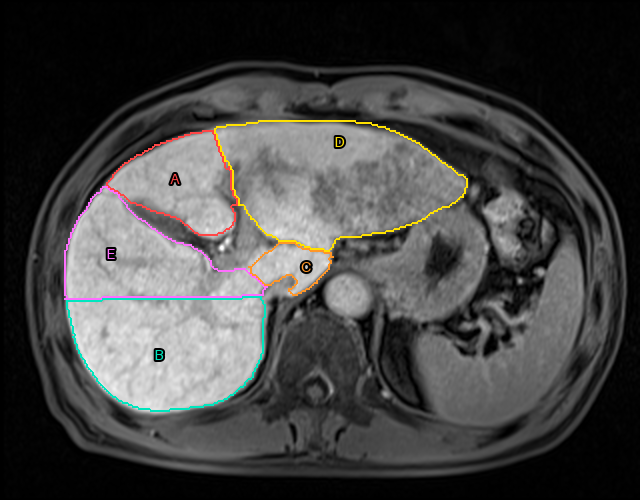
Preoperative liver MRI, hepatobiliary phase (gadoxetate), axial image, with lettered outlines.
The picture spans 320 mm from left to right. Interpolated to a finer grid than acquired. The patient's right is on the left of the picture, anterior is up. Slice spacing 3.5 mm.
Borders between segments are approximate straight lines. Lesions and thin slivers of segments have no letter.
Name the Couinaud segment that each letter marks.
A: segment IV
B: segment VII
C: segment I
D: segment III
E: segment VIII